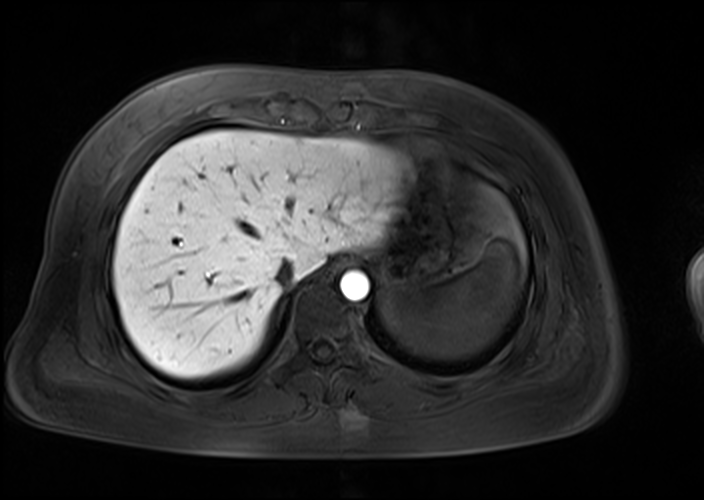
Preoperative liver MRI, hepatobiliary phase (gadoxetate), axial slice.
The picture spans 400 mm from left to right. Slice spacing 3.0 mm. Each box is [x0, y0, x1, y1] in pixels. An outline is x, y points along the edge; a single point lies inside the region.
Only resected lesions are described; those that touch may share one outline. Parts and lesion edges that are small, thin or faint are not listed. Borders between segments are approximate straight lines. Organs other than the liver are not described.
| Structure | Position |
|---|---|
| S1 | outline 294,242 311,246 318,252 325,254 325,261 313,271 300,277 299,281 292,281 294,266 286,257 286,248 |
| S2 | [284, 136, 409, 255] |
| S4 | outline 214,130 283,136 289,220 289,245 285,253 168,151 176,142 |
| S7 | outline 266,278 277,282 279,295 267,314 259,345 239,363 205,375 182,377 160,369 138,349 124,323 124,314 201,298 |
| S8 | outline 166,152 175,156 285,255 273,277 122,315 114,285 116,236 132,194 148,168 |
No lesion that was later resected is cut by this slice.